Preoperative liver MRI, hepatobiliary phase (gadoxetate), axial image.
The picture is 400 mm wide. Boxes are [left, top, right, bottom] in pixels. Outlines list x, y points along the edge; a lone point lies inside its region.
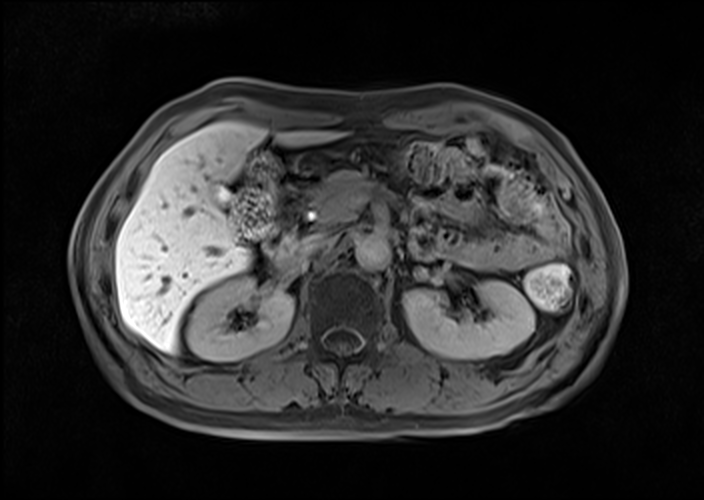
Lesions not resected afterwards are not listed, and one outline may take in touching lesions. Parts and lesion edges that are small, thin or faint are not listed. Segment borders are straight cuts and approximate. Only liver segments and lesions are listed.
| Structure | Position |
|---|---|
| segment 4 | (217, 153) |
| segment 5 | (174, 228) |
| segment 6 | (153, 311) |